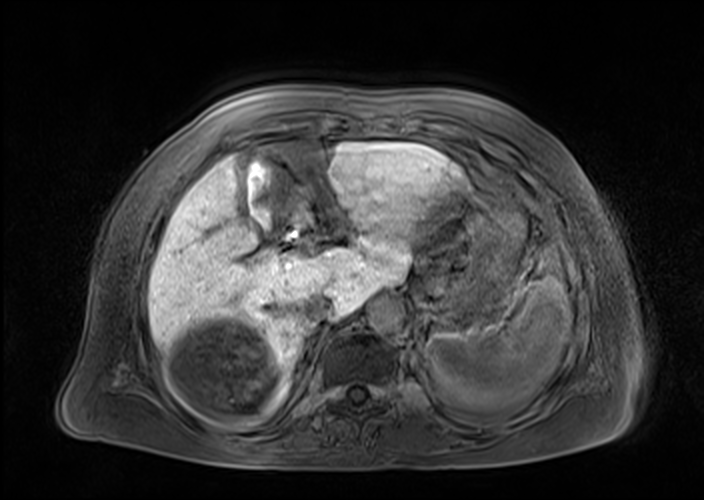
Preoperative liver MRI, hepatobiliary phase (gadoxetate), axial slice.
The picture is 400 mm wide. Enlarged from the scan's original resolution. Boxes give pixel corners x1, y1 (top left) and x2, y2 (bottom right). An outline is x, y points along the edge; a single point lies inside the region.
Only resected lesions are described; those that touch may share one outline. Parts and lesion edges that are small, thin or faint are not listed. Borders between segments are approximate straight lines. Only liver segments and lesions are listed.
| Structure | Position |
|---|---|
| Couinaud segment I | outline 360,234 390,242 405,240 411,248 411,269 399,285 376,291 357,311 347,317 338,317 332,300 323,289 318,287 308,291 304,262 334,246 353,248 354,240 |
| Couinaud segment III | outline 344,140 423,142 461,162 467,181 457,189 450,189 433,206 415,239 376,239 354,225 352,216 342,209 328,181 332,146 |
| Couinaud segment IV | outline 224,158 233,158 233,163 235,164 235,171 237,172 237,187 235,188 235,193 226,185 226,182 214,169 214,166 and point (298, 212) |
| Couinaud segment V | outline 212,168 235,194 237,219 251,228 260,248 271,248 278,256 293,250 307,258 303,262 303,275 309,293 303,299 185,311 148,311 150,270 162,234 180,200 |
| Couinaud segment VI | outline 294,300 301,300 301,311 307,324 303,349 291,366 285,399 265,421 253,427 214,425 186,411 168,393 162,375 164,354 150,335 148,312 185,312 |
| lesion | outline 204,318 241,320 265,340 279,368 279,393 271,407 243,427 228,427 202,419 168,387 164,377 164,356 174,336 182,328; in Couinaud segment VI; longest diameter 69 mm here; darker than the surrounding parenchyma |